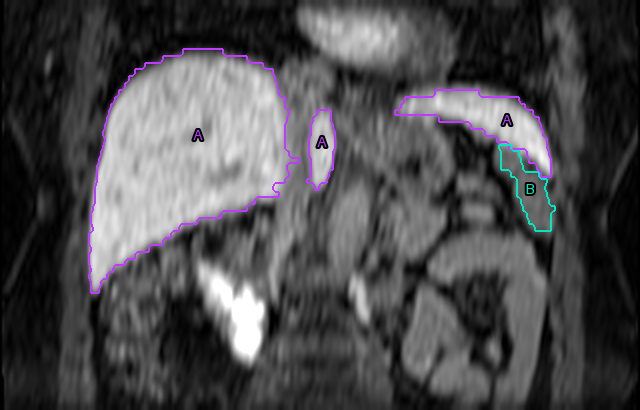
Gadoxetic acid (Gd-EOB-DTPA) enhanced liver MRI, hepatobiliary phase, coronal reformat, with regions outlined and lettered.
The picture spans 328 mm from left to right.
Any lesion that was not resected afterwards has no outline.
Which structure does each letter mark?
A: liver
B: spleen